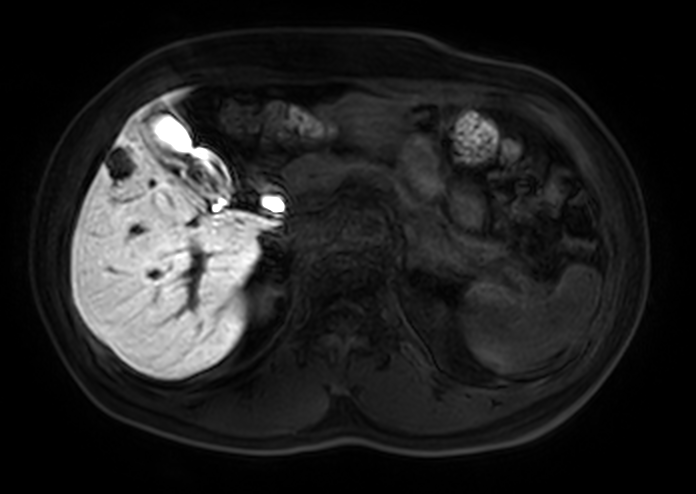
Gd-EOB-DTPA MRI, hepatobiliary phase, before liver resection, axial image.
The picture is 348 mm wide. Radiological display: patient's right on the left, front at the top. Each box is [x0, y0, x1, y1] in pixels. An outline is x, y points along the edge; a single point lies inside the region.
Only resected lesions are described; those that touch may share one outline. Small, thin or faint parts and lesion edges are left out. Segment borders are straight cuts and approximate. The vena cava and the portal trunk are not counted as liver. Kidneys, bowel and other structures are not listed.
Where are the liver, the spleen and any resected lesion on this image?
The liver lies at outline 184,86 193,91 152,109 143,118 139,135 158,166 205,196 201,211 185,223 193,232 210,214 243,212 285,225 253,238 257,255 245,270 241,296 247,306 245,329 233,349 191,379 156,379 130,367 78,315 70,281 70,248 82,217 80,204 132,112. Spleen: outline 574,268 593,268 599,295 589,317 567,338 565,347 556,349 547,359 523,367 506,367 505,371 484,365 472,353 464,337 464,324 460,323 466,308 511,308 541,300. Hepatic lesion: [102, 140, 139, 187], in segment V, longest diameter 25 mm here.